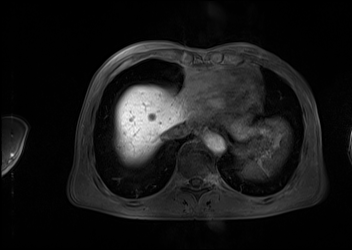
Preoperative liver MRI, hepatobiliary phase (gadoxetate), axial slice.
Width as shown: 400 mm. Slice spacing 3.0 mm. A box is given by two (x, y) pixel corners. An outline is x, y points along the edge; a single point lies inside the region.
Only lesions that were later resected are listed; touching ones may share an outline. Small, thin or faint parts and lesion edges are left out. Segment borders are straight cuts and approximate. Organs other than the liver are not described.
S4 occupies outline (141, 86) (159, 88) (168, 93) (174, 98) (178, 99) (184, 105) (184, 117) (183, 119) (178, 122) (172, 116) (171, 116) (165, 110) (164, 110) (157, 103) (156, 103) (149, 96) (148, 96) (138, 87). S7 occupies outline (157, 140) (158, 140) (158, 142) (155, 147) (142, 160) (128, 161) (125, 159) (121, 152) (122, 151). S8 occupies outline (135, 87) (142, 91) (177, 122) (163, 131) (159, 135) (158, 139) (121, 151) (118, 142) (117, 111) (124, 96). The lesion is seen at outline (151, 109) (153, 109) (154, 110) (154, 113) (153, 113) (152, 114) (151, 113) (150, 113) (149, 112) (149, 111), lying in S8, 7 mm across on this slice.